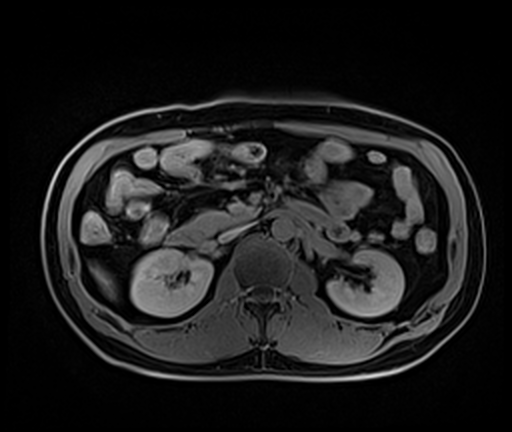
Gadoxetic acid (Gd-EOB-DTPA) enhanced liver MRI, hepatobiliary phase, transverse slice.
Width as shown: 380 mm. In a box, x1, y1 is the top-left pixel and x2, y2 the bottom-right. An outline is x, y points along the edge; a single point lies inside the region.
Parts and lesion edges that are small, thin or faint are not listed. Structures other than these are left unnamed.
{"right paraspinal musculature": "x1=134 y1=312 x2=259 y2=361", "left paraspinal musculature": "x1=268 y1=300 x2=383 y2=363"}